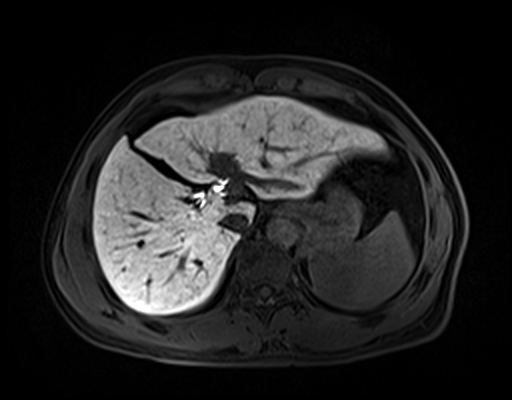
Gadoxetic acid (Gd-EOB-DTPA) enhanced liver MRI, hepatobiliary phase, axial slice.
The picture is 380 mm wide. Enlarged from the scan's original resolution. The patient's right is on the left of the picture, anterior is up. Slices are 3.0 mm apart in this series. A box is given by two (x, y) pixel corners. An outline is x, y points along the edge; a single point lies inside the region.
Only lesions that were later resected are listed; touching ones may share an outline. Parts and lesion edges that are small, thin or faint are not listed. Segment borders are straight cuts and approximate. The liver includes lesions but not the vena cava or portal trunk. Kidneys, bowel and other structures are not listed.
The liver is seen at (94, 138)-(237, 313) and (136, 96)-(383, 197) and (226, 202)-(255, 219). The spleen occupies (310, 212)-(411, 305).
No resected lesion lies on this slice.